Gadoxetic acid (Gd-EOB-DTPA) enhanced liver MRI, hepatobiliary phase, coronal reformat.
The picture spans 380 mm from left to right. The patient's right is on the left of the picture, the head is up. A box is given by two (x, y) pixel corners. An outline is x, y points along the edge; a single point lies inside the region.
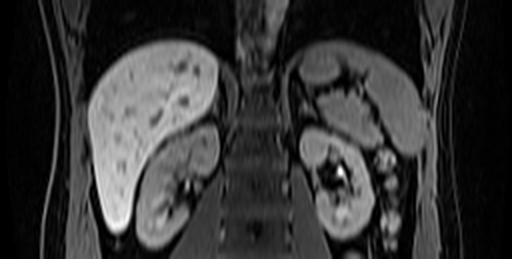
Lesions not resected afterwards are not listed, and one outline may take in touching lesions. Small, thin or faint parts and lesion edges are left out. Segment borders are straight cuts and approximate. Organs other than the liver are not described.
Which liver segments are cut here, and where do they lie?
Segment VI is seen at outline (91, 101) (209, 101) (201, 116) (197, 116) (189, 124) (183, 124) (181, 128) (175, 128) (172, 133) (166, 133) (159, 144) (147, 154) (135, 183) (131, 213) (127, 225) (122, 230) (110, 229) (98, 193) (88, 124). Segment VII: (92, 40)-(217, 100).
No lesion that was later resected is cut by this slice.